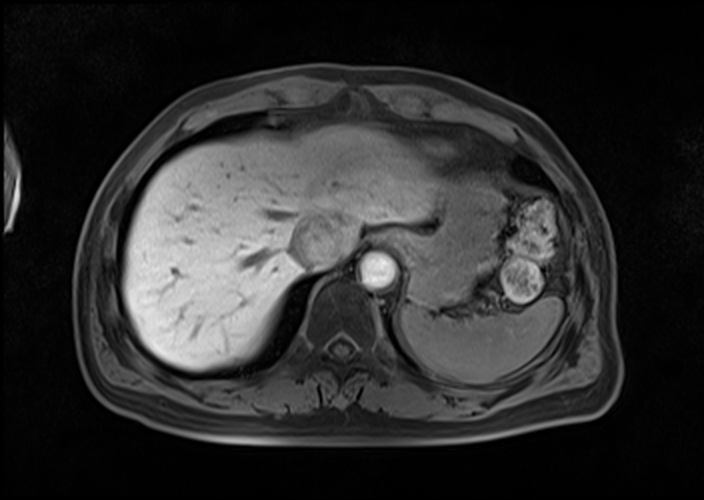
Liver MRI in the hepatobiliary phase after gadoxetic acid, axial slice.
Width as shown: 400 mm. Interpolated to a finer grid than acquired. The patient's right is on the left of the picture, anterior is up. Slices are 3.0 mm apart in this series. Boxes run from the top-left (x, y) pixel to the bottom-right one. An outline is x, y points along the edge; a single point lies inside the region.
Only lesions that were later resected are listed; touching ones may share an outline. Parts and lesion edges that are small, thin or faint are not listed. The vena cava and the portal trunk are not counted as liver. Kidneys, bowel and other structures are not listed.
Anatomy and findings:
- Liver: (126, 126) to (439, 369)
- Spleen: (402, 298) to (557, 379)
- Liver lesion: (294, 210) to (359, 257); 39 mm across on this slice